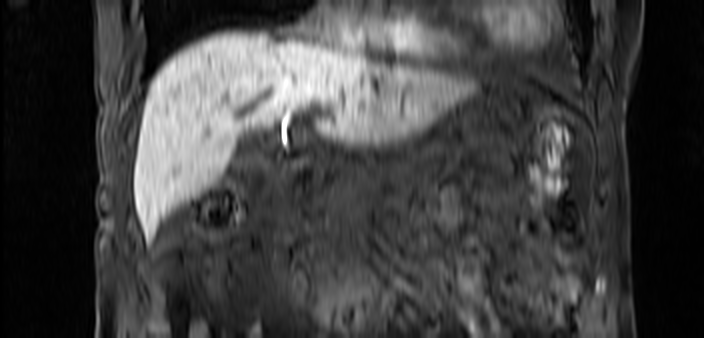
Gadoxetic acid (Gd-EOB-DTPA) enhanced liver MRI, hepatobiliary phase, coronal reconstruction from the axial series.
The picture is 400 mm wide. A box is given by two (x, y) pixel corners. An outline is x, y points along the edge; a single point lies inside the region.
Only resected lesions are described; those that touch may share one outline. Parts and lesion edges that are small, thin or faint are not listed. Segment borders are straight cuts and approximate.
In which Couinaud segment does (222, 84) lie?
S8.
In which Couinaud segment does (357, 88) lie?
S2.
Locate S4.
Outline (275, 42) (308, 42) (311, 48) (327, 48) (333, 53) (333, 72) (320, 105) (307, 105) (298, 115) (285, 115) (283, 120) (275, 120) (272, 126) (267, 126).
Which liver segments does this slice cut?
S2, S3, S4, S5 and S8.
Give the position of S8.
Outline (213, 32) (264, 32) (273, 43) (265, 125) (253, 126) (250, 131) (142, 131) (144, 107) (152, 80) (175, 53) (188, 48) (191, 42) (210, 37).